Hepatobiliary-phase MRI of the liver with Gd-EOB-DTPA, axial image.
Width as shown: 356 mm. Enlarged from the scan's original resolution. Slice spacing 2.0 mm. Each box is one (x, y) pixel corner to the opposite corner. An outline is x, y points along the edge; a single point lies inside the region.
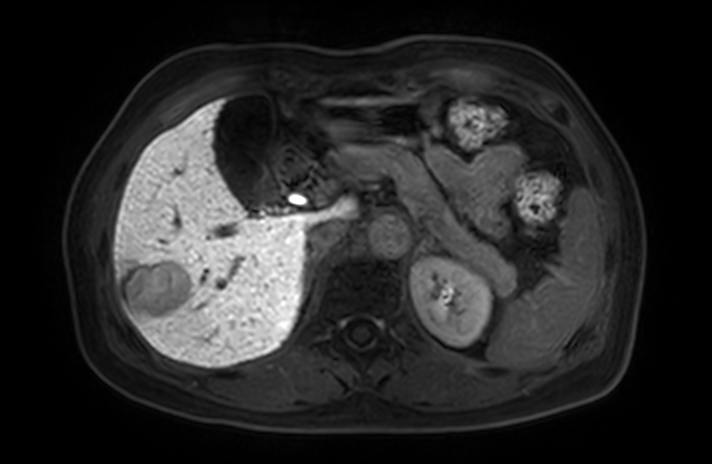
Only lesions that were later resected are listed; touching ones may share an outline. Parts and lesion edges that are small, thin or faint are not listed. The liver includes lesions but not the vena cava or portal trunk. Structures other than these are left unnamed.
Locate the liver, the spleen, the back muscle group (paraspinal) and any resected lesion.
The liver occupies outline 208,104 217,104 211,128 215,167 245,213 250,218 301,216 305,220 301,293 287,335 271,351 229,365 198,365 156,349 128,315 116,275 116,222 132,170 142,152 160,134. Spleen: outline 576,188 595,202 601,234 591,303 571,335 547,357 519,365 496,363 490,357 490,342 502,312 514,300 535,294 560,269 566,198. The right back muscle group (paraspinal) occupies outline 304,352 336,364 347,362 357,377 350,383 343,375 334,375 341,393 329,401 291,405 238,403 214,389 214,380 239,384 248,376 297,360. The left back muscle group (paraspinal) is seen at outline 406,352 441,360 478,376 515,376 517,381 495,397 416,401 392,395 386,389 390,374 384,373 374,381 372,366 385,356 398,372 405,372 402,356. The focal liver lesion is seen at outline 144,262 175,262 189,274 193,289 181,309 156,317 138,311 122,299 122,274 134,264, measuring 38 mm on this slice, hypointense relative to the liver.